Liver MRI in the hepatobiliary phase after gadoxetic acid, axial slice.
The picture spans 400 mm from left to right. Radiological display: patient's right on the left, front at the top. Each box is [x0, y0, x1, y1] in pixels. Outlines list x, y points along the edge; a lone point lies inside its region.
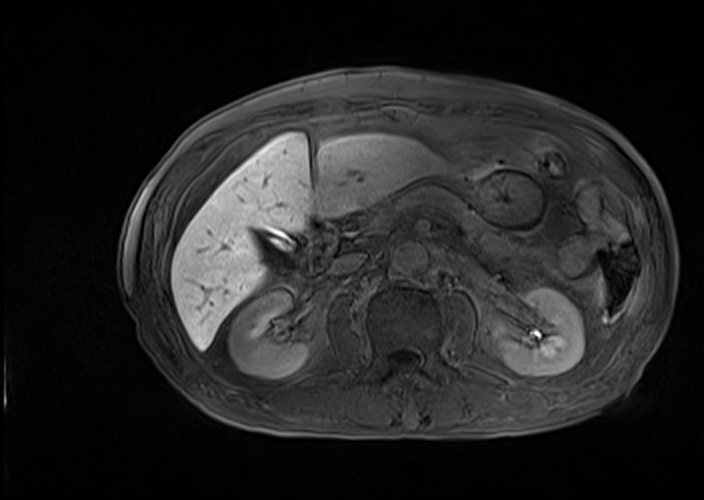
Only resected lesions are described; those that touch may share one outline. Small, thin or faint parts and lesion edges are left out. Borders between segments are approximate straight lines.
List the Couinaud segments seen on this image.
Couinaud segments III, IV, V and VI.
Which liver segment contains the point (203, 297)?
Couinaud segment VI.